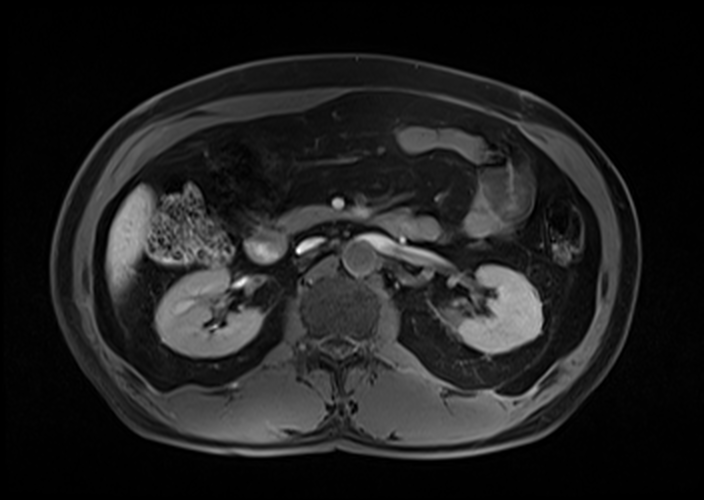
Gd-EOB-DTPA MRI, hepatobiliary phase, before liver resection, transverse slice.
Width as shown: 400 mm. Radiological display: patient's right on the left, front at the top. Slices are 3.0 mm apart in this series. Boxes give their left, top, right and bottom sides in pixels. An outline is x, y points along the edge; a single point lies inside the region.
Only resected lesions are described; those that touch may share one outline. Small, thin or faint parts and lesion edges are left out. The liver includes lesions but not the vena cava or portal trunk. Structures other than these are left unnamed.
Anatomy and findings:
- Liver: left=108, top=186, right=153, bottom=293
- Right paraspinal muscle group: left=170, top=370, right=331, bottom=439
- Left paraspinal muscle group: left=346, top=370, right=505, bottom=441
No lesion that was later resected is cut by this slice.